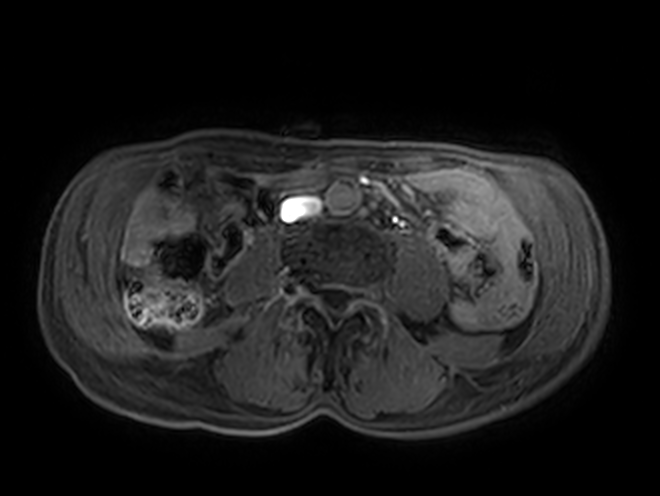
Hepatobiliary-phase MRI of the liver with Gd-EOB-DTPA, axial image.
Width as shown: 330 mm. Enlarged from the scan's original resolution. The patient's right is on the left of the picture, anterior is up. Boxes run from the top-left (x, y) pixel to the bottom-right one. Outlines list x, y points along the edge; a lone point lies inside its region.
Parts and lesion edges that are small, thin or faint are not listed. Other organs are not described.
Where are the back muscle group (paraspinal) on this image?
Right back muscle group (paraspinal): outline 260,318 272,326 285,326 293,351 303,354 307,381 296,379 293,389 305,394 305,401 291,411 268,407 257,399 236,397 218,381 224,358 244,341 246,334 256,329. Left back muscle group (paraspinal): outline 386,322 403,328 415,347 439,364 443,385 427,403 415,409 376,411 373,417 358,417 350,407 350,394 360,391 354,372 362,358 378,357 372,344.